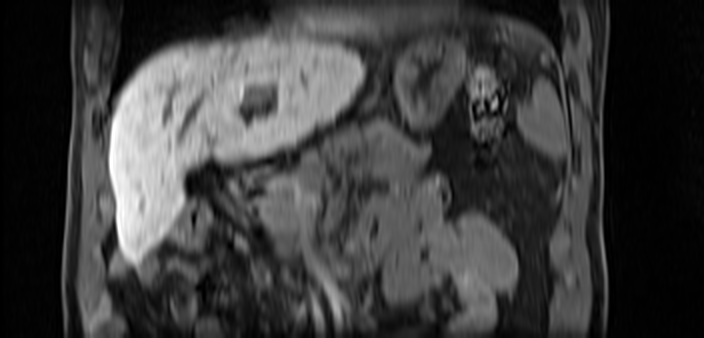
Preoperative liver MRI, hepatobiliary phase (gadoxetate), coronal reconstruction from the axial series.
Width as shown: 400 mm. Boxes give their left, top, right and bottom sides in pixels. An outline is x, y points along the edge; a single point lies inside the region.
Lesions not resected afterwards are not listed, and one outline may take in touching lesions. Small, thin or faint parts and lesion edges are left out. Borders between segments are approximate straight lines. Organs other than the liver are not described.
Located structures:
- Couinaud segment II: outline (297, 37) (304, 37) (307, 42) (342, 42) (363, 64) (365, 72) (361, 88) (336, 116) (272, 115) (278, 109) (278, 85) (294, 67) (288, 43)
- Couinaud segment III: outline (263, 116) (334, 116) (335, 120) (327, 120) (324, 126) (317, 126) (306, 136) (297, 136) (292, 147) (275, 147) (272, 152) (259, 153) (252, 141) (252, 133) (246, 127) (251, 121) (261, 121)
- Couinaud segment IV: outline (244, 37) (286, 42) (293, 67) (281, 83) (253, 83) (239, 101) (237, 114) (259, 157) (221, 163) (212, 143) (204, 141) (208, 96) (200, 91) (209, 79) (220, 77)
- Couinaud segment V: outline (114, 116) (203, 116) (207, 128) (203, 141) (211, 143) (213, 149) (213, 157) (203, 157) (183, 175) (187, 199) (181, 215) (163, 233) (157, 246) (143, 254) (138, 268) (133, 268) (122, 257) (118, 241) (116, 202) (108, 167)
- Couinaud segment VIII: outline (229, 37) (243, 40) (233, 43) (239, 51) (219, 77) (209, 78) (199, 91) (207, 96) (203, 115) (114, 115) (122, 85) (155, 53) (164, 48) (190, 48) (193, 42) (226, 42)